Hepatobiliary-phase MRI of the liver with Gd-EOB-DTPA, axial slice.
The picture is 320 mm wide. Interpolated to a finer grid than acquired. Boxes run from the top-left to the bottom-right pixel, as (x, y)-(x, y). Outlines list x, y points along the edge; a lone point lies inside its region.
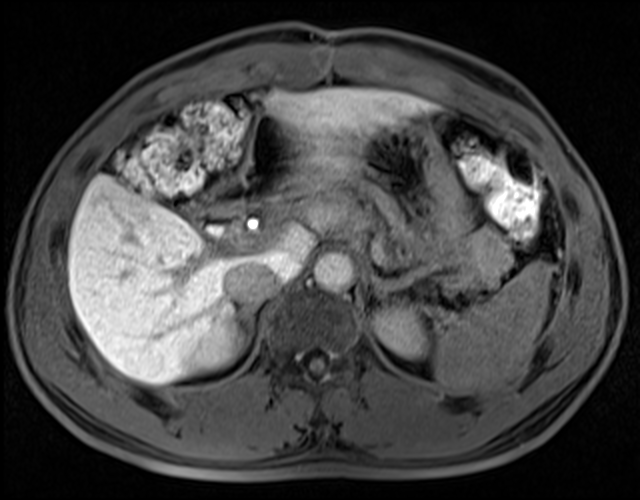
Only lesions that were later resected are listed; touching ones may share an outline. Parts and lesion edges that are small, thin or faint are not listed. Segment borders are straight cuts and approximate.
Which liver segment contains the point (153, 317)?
S6.
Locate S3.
Outline (326, 88) (399, 92) (425, 102) (427, 107) (393, 123) (352, 131) (339, 140) (335, 161) (316, 161) (312, 144) (270, 109) (268, 98) (274, 92) (303, 94).
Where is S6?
Outline (72, 228) (223, 274) (219, 299) (225, 306) (225, 355) (215, 363) (198, 363) (163, 383) (142, 381) (120, 371) (98, 349) (74, 307) (70, 293).
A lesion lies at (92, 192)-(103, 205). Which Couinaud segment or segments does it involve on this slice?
S5.
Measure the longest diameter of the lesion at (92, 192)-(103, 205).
About 8 mm.
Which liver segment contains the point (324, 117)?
S3.
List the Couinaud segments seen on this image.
S1, S3, S5 and S6.
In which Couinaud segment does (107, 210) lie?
S5.